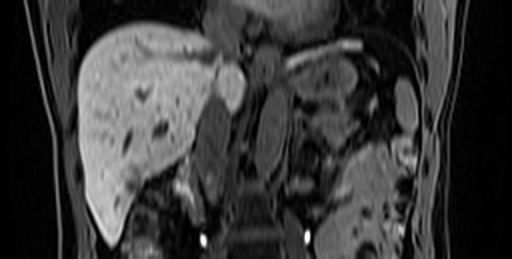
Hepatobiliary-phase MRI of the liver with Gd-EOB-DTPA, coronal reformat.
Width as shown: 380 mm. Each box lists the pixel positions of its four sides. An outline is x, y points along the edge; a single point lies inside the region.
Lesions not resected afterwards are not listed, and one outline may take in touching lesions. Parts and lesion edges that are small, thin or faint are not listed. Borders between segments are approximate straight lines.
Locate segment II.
(309, 56).
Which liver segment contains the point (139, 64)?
Segment VIII.
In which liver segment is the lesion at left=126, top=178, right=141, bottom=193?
Segment V.
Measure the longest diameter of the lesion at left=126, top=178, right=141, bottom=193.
About 13 mm.
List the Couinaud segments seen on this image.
Segments I, II, V and VIII.